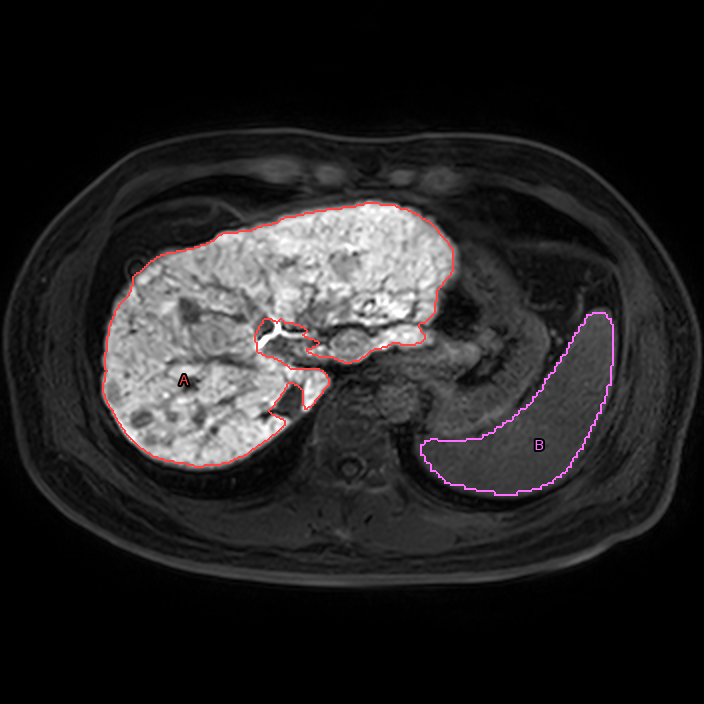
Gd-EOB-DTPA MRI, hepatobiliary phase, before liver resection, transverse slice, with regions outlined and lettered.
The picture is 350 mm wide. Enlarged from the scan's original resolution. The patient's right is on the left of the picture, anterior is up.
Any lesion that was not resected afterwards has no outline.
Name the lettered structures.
A: liver
B: spleen